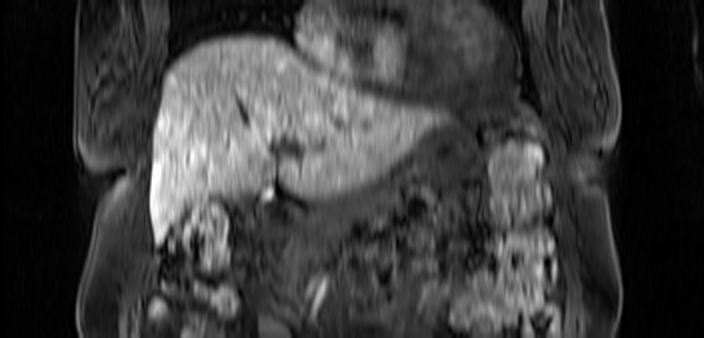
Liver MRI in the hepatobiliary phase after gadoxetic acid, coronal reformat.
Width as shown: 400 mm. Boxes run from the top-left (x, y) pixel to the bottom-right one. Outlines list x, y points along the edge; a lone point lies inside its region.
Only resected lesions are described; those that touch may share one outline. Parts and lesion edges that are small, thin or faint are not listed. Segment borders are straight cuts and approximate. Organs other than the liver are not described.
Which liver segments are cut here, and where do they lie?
Segment II is seen at (358, 122). Segment III lies at (316, 175). Segment IV: (244, 100). Segment V is seen at (171, 185). Segment VIII: (167, 137).
No lesion that was later resected is cut by this slice.